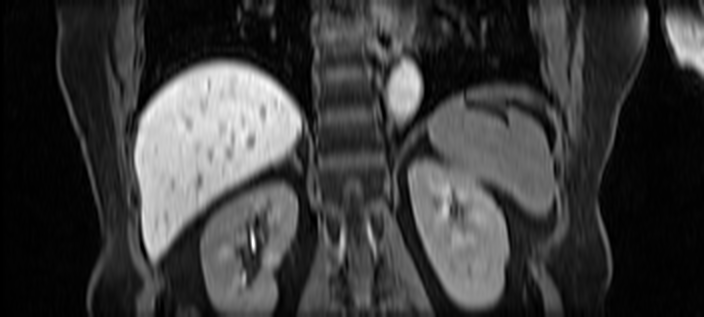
Gadoxetic acid (Gd-EOB-DTPA) enhanced liver MRI, hepatobiliary phase, coronal reconstruction from the axial series.
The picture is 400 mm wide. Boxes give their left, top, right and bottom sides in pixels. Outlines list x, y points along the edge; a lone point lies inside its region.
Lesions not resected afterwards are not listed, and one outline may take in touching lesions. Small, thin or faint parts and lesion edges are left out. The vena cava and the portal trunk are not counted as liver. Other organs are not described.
The liver occupies left=136, top=63, right=299, bottom=258. The spleen occupies left=428, top=95, right=551, bottom=216.
No lesion that was later resected is cut by this slice.